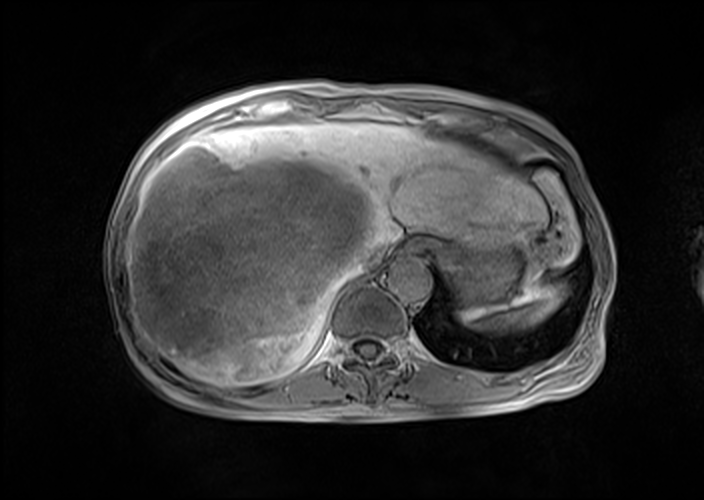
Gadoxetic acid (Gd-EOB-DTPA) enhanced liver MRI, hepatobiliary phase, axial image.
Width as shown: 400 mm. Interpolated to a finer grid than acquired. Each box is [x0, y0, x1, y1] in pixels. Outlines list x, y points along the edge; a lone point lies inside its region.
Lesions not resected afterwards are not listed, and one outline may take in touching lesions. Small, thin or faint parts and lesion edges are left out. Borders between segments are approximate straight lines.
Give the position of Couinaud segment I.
Outline 384,218 391,218 392,220 399,222 399,225 403,230 403,235 391,243 382,243 381,245 374,245 373,247 366,247 366,238 370,234 374,233 374,230 380,225 380,222.
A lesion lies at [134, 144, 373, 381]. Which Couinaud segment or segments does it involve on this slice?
Couinaud segments VII and VIII.
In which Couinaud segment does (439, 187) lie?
Couinaud segment II.
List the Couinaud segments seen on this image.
Couinaud segments I, II, IV, VII and VIII.
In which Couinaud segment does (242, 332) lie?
Couinaud segment VII.